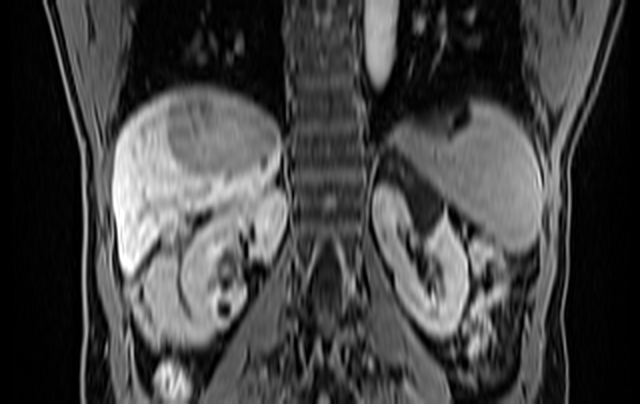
Hepatobiliary-phase MRI of the liver with Gd-EOB-DTPA, coronal reformatted image.
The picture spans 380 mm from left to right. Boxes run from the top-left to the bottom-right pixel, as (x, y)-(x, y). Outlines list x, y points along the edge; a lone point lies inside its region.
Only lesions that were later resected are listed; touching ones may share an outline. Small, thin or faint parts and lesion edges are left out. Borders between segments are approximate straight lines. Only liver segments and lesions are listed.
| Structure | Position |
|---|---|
| segment 6 | outline (114, 172) (275, 172) (275, 180) (260, 196) (243, 196) (240, 201) (227, 201) (224, 206) (209, 206) (206, 211) (187, 211) (178, 221) (163, 226) (161, 236) (155, 238) (135, 276) (127, 282) (118, 256) (118, 228) (112, 210) |
| segment 7 | outline (183, 86) (208, 86) (211, 91) (228, 91) (243, 101) (254, 101) (257, 109) (277, 127) (281, 142) (277, 170) (113, 171) (118, 132) (128, 117) (139, 106) (148, 106) (157, 96) (168, 96) |
| hepatic lesion | outline (179, 91) (228, 91) (237, 101) (254, 101) (257, 109) (277, 127) (275, 155) (267, 162) (267, 170) (257, 171) (254, 176) (237, 176) (234, 181) (191, 181) (185, 176) (172, 160) (166, 129) (170, 102); in segment 7; 70 mm across on this slice; hypointense relative to the liver |